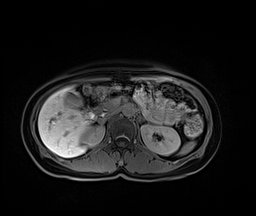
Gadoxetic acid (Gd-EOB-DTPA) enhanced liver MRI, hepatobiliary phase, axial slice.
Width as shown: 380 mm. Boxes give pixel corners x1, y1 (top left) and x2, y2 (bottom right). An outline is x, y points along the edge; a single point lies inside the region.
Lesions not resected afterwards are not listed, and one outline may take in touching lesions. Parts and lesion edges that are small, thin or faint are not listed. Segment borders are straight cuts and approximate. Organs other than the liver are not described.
S5 occupies outline 61,90 64,90 64,104 71,109 78,111 85,120 85,123 61,121 38,122 40,111 45,102 50,96. S6 occupies outline 48,122 86,124 85,129 78,139 78,145 83,149 84,151 75,156 65,157 51,150 43,142 39,132 38,125 38,123.